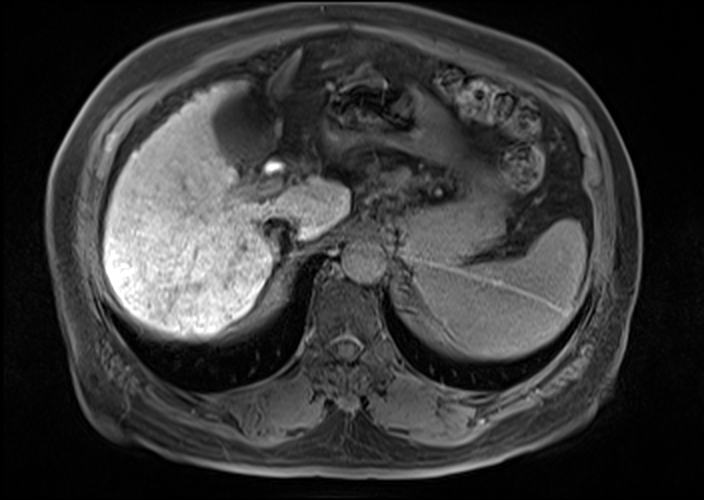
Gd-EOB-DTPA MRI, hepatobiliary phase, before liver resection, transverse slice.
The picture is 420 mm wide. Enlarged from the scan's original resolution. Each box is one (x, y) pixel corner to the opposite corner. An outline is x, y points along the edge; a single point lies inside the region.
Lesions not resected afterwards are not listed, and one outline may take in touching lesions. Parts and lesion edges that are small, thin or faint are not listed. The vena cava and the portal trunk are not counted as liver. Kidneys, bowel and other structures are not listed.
{"liver": "(102, 80) to (271, 339) and (272, 176) to (349, 239)", "spleen": "(416, 222) to (585, 353)"}
No resected lesion lies on this slice.